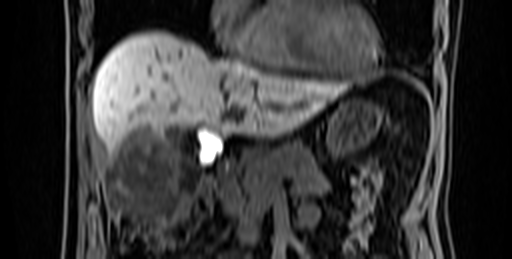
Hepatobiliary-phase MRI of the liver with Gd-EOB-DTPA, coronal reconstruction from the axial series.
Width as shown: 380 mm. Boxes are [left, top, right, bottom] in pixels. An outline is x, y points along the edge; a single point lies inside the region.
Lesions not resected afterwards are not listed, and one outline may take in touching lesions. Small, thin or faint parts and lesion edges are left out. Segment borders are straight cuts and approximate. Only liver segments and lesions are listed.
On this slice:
- Segment II: (251, 91)
- Segment III: (258, 123)
- Segment IV: (209, 83)
- Segment V: (147, 178)
- Segment VIII: (137, 76)
- Liver lesion: [102, 130, 181, 218]; located in segment V; measuring 72 mm on this slice; hypointense relative to the liver